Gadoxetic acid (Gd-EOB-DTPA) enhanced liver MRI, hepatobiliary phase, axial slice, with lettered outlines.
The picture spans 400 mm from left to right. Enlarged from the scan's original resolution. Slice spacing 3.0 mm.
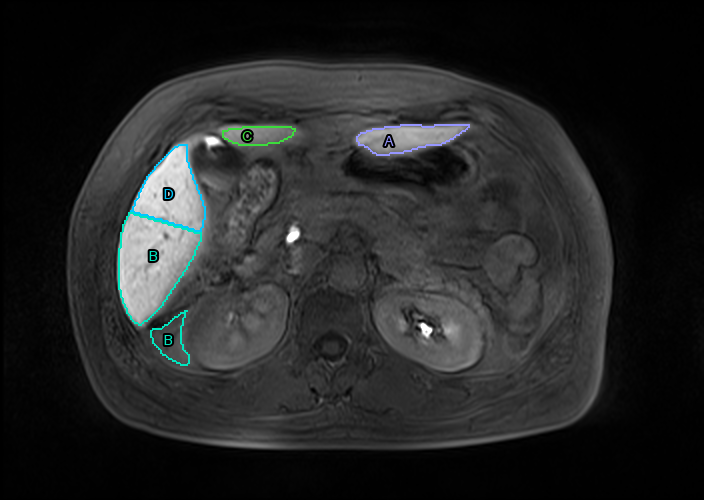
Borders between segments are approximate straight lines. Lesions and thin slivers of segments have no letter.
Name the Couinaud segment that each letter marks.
A: S3
B: S6
C: S4
D: S5